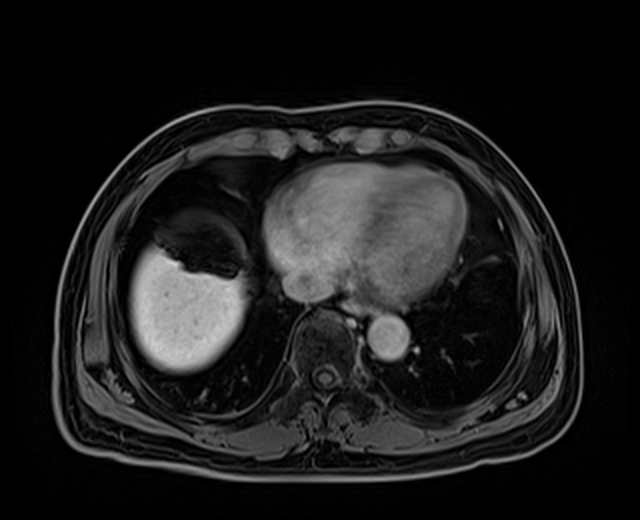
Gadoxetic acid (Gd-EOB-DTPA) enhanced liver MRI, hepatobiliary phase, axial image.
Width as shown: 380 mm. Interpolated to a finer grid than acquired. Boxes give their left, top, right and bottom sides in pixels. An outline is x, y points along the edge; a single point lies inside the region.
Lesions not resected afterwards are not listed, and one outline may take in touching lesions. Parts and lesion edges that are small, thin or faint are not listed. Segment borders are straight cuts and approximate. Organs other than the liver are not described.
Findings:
- Couinaud segment VII: outline (244, 282) (245, 305) (241, 317) (229, 339) (211, 359) (195, 367) (174, 369) (158, 363) (146, 353) (136, 331) (134, 310) (161, 306)
- Couinaud segment VIII: outline (150, 250) (159, 250) (190, 274) (209, 274) (222, 280) (243, 278) (243, 283) (145, 309) (134, 309) (134, 278) (142, 258)
No resected lesion lies on this slice.